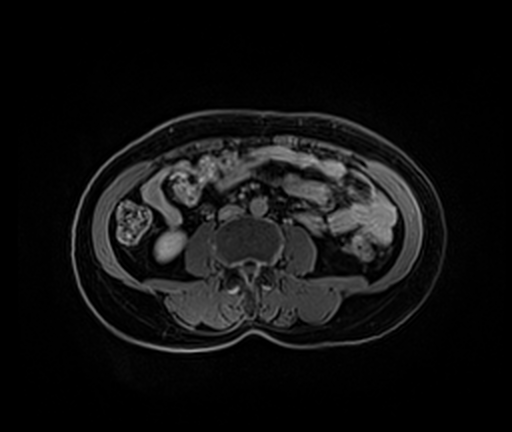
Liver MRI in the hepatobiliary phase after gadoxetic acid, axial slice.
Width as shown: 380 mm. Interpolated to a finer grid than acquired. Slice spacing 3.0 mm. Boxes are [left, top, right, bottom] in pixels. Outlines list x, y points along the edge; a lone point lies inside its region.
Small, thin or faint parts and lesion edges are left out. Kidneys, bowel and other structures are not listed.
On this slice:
- Right paraspinal musculature: outline 210,278 219,280 218,292 227,294 233,290 239,300 240,312 243,306 241,317 227,327 212,327 202,323 201,319 197,323 188,323 175,311 166,307 168,296 195,292 200,284
- Left paraspinal musculature: outline 286,284 325,290 337,296 337,303 319,321 302,321 296,313 289,325 274,325 280,312 276,311 267,321 264,319 266,292 273,290 285,296